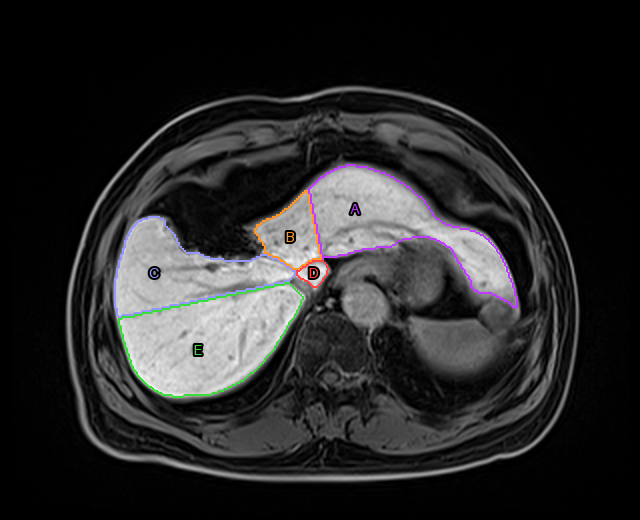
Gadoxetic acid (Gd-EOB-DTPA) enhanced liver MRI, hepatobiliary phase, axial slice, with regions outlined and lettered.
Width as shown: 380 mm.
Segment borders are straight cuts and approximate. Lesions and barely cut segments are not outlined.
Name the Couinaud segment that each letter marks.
A: segment II (left lateral section, superior)
B: segment IV (left medial section)
C: segment VIII (right anterior section, superior)
D: segment I (caudate lobe)
E: segment VII (right posterior section, superior)